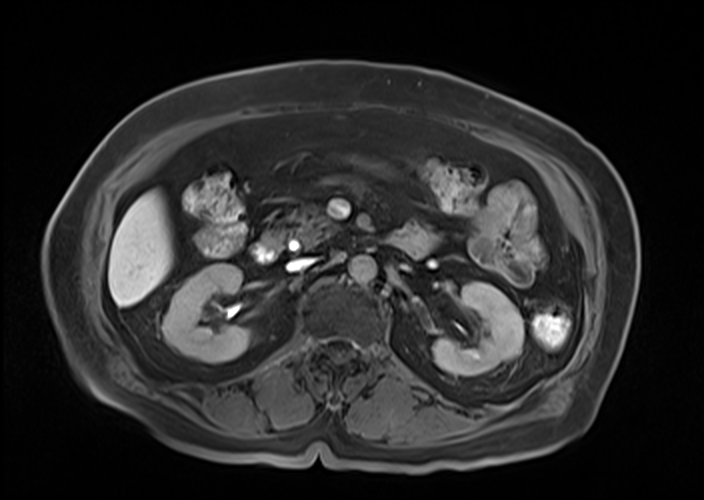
Liver MRI in the hepatobiliary phase after gadoxetic acid, axial image.
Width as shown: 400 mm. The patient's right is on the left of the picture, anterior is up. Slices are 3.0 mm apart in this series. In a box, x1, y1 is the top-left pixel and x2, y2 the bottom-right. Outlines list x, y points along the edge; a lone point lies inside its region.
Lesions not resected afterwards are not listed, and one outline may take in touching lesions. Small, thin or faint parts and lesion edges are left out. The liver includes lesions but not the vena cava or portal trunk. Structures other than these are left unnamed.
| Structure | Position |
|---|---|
| liver | x1=108 y1=184 x2=173 y2=307 |
| right paraspinal musculature | x1=202 y1=370 x2=325 y2=433 |
| left paraspinal musculature | x1=342 y1=378 x2=473 y2=443 |